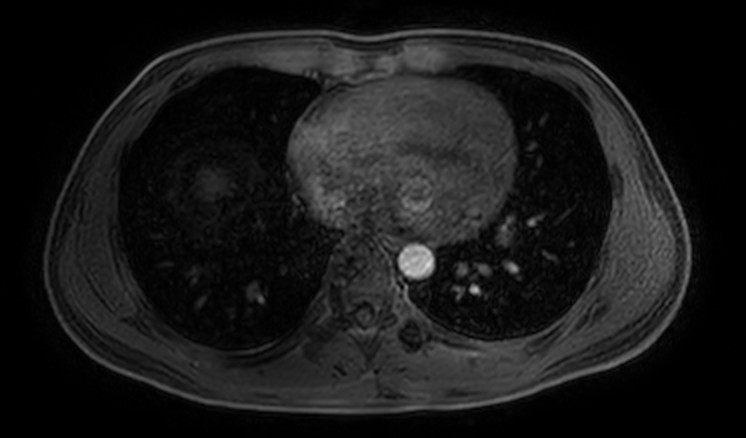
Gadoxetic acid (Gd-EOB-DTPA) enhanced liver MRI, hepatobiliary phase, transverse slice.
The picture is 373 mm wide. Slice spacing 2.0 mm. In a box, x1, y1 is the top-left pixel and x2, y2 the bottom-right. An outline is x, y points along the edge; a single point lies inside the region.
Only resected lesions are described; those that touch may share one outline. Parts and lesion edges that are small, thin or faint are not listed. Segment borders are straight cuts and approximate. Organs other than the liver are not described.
On this slice:
- S8: outline 206,172 217,172 227,178 227,191 215,201 204,199 202,193 202,176
No resected lesion lies on this slice.